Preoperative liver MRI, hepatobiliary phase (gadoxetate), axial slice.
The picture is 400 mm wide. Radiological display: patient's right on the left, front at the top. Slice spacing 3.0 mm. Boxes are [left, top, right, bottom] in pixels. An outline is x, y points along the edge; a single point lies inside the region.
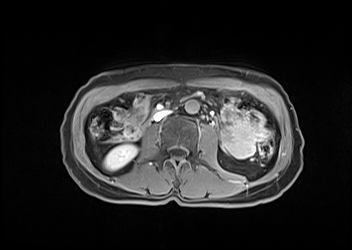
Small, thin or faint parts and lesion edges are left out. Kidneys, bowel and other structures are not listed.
{"right paraspinal muscle group (erector spinae)": "[119, 166, 172, 194]", "left paraspinal muscle group (erector spinae)": "[181, 169, 242, 198]"}